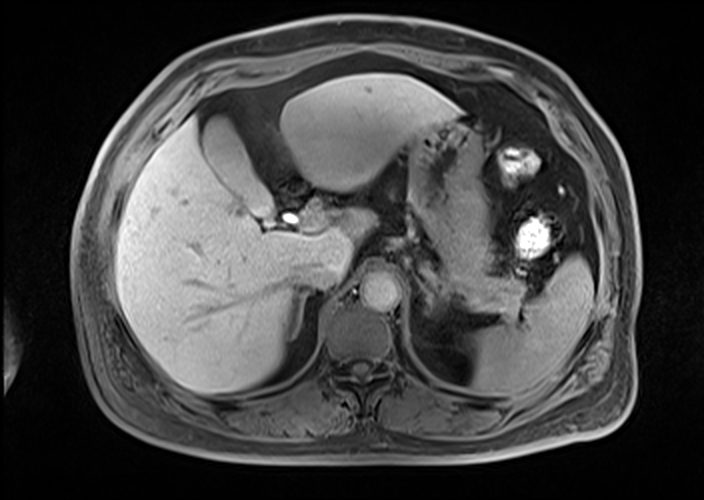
Hepatobiliary-phase MRI of the liver with Gd-EOB-DTPA, transverse slice.
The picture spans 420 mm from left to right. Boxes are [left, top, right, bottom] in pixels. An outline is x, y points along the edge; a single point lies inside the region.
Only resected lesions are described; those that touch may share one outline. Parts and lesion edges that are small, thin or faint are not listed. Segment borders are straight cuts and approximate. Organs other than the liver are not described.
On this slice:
- Segment I: [304, 226, 353, 283]
- Segment III: [280, 74, 463, 191]
- Segment V: outline 192,114 197,116 197,153 223,189 229,192 237,209 253,220 260,232 281,230 303,236 303,253 289,269 136,277 116,281 118,226 126,200 154,152
- Segment VI: [118, 270, 287, 393]